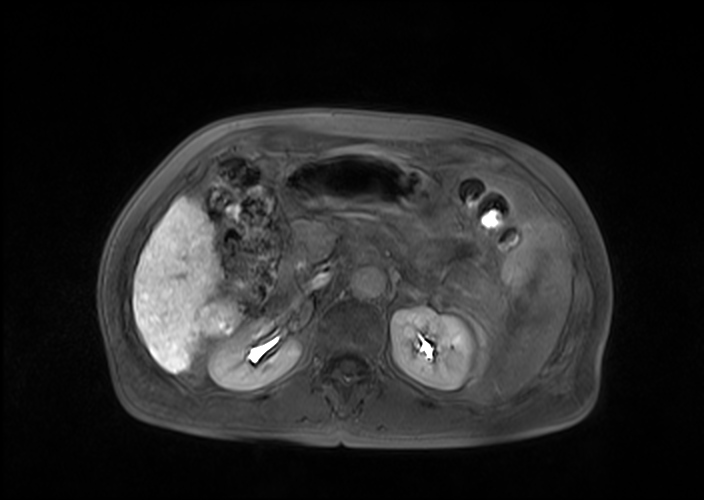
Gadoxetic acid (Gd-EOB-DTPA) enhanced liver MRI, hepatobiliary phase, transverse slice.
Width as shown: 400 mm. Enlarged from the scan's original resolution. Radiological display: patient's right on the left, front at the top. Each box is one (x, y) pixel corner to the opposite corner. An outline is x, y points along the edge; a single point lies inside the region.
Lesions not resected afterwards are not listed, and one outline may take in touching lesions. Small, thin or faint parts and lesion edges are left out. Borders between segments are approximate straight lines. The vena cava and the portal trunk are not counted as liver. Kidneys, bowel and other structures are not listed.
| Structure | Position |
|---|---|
| liver | (132, 196) to (233, 371) |
| spleen | outline 544,260 557,260 571,272 567,315 543,363 517,389 508,391 502,385 504,358 508,357 540,295 |
| right paraspinal musculature | (293, 402) |
| left paraspinal musculature | (393, 409) |